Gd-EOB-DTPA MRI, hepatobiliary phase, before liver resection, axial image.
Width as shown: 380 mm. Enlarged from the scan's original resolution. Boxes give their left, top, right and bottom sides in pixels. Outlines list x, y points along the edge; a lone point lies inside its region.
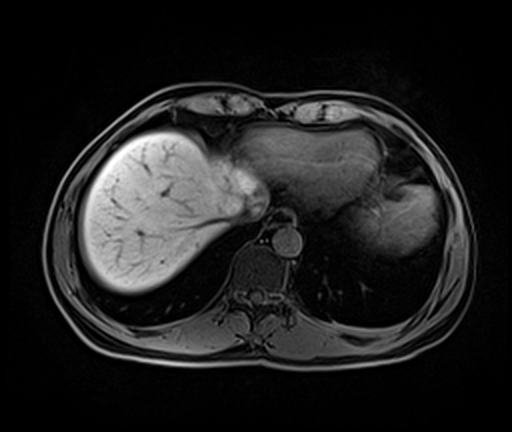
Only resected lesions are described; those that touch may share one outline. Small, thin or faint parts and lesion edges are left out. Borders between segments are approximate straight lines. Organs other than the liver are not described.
Segment 2: left=236, top=166, right=267, bottom=205. Segment 4 lies at outline (140, 132) (167, 132) (189, 138) (208, 160) (235, 164) (239, 207) (134, 137). Segment 7 is seen at left=84, top=232, right=221, bottom=293. Segment 8 lies at outline (132, 138) (137, 138) (233, 204) (237, 211) (231, 217) (225, 218) (229, 222) (223, 226) (225, 231) (150, 231) (84, 237) (84, 196) (90, 178) (96, 168) (101, 166) (118, 146).